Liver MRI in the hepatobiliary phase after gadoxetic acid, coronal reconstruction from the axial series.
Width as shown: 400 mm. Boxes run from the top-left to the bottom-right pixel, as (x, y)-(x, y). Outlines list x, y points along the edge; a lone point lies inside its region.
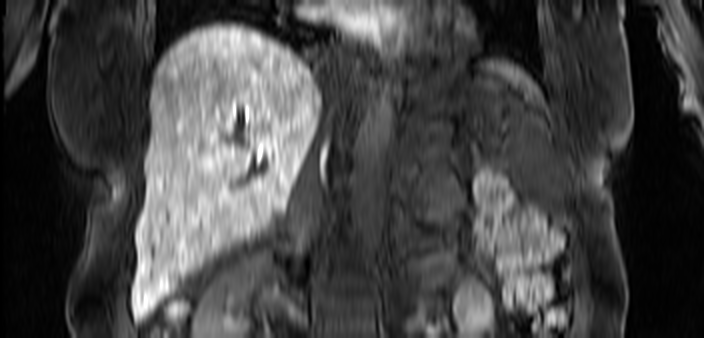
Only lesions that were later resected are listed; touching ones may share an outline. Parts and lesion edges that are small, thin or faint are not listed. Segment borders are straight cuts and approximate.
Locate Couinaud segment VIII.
Outline (213, 21) (234, 21) (221, 30) (227, 37) (258, 42) (259, 53) (307, 64) (319, 85) (311, 93) (323, 96) (323, 109) (304, 163) (144, 163) (148, 91) (156, 64) (177, 37).
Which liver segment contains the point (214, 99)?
Couinaud segment VIII.
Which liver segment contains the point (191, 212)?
Couinaud segment V.
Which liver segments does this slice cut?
Couinaud segments I, V, VII and VIII.